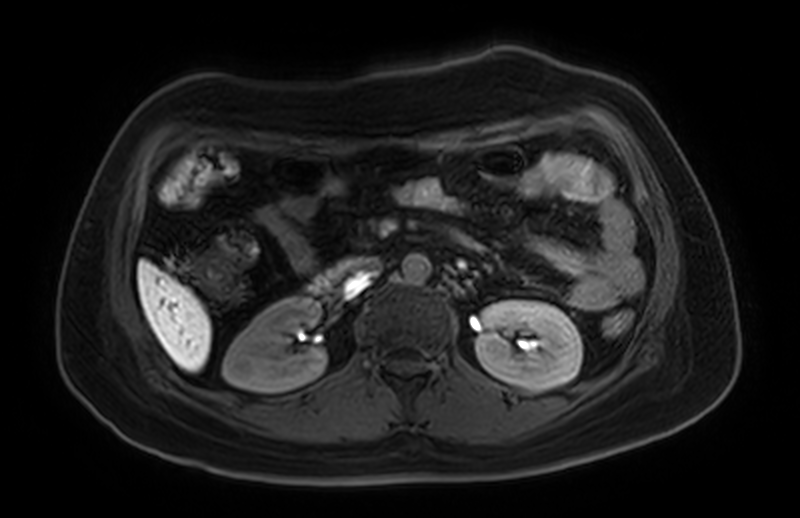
Liver MRI in the hepatobiliary phase after gadoxetic acid, transverse slice.
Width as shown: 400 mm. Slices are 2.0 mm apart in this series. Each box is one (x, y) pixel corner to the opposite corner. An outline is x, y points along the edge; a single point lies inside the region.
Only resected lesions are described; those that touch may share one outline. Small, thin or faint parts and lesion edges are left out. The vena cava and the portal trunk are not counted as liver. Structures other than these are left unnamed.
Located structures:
- Liver: (138, 262) to (209, 369)
- Right paraspinal muscle group: (246, 378) to (401, 439)
- Left paraspinal muscle group: (414, 378) to (567, 439)